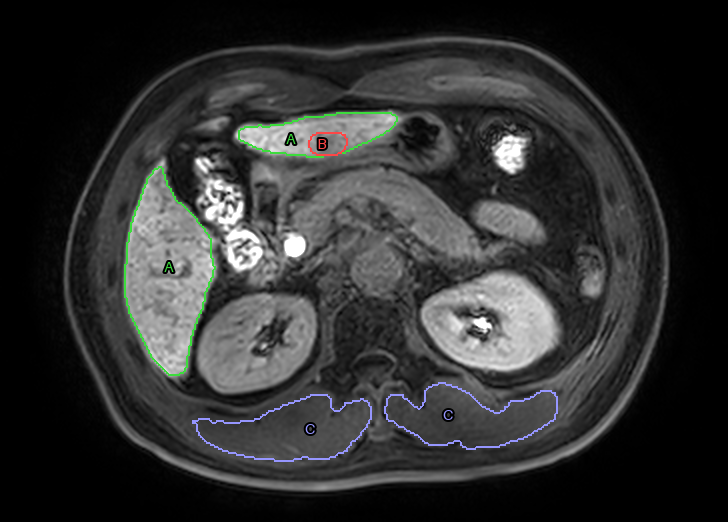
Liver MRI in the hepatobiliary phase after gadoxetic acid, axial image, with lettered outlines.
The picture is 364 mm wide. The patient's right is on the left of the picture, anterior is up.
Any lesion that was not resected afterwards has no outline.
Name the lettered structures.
A: liver
B: lesion (later resected)
C: paraspinal muscle group (erector spinae)